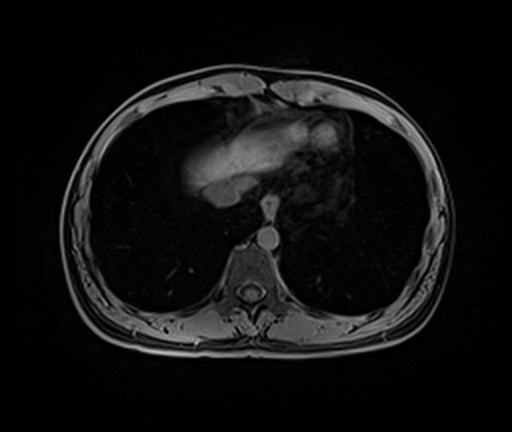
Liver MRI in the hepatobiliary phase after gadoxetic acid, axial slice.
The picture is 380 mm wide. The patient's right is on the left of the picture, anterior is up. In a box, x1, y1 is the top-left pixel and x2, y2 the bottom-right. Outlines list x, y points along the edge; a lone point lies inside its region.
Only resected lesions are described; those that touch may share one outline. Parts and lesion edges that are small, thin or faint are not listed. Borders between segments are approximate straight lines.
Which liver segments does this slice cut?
Segments II, IV and VIII.
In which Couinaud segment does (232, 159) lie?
Segment IV.
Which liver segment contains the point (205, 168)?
Segment VIII.
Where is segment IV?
Outline 236,140 243,140 247,146 245,167 241,171 226,173 214,157 214,152 220,148 227,148.
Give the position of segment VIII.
Outline 202,154 213,154 213,157 217,160 217,163 221,166 221,169 225,172 225,175 219,179 212,179 211,181 196,187 195,185 192,185 188,179 188,164 194,158 197,158.